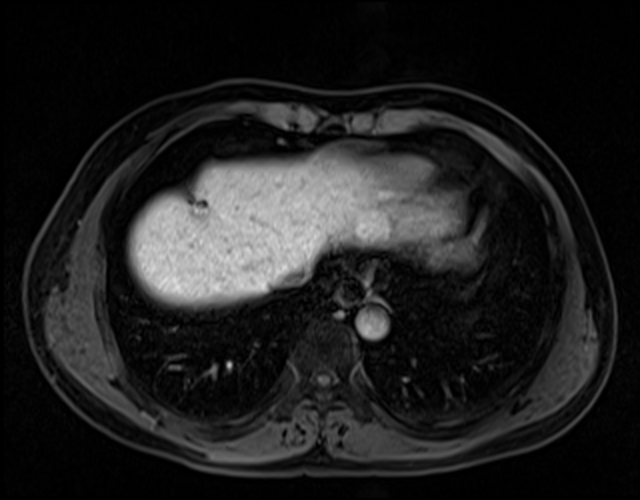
Gd-EOB-DTPA MRI, hepatobiliary phase, before liver resection, axial image.
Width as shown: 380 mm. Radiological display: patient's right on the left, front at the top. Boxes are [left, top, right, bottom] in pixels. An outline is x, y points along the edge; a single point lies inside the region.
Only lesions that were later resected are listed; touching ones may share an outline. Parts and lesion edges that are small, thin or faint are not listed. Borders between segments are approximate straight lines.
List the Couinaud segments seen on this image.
Segments 2, 4, 7 and 8.
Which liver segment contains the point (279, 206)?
Segment 4.
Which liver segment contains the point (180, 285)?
Segment 7.